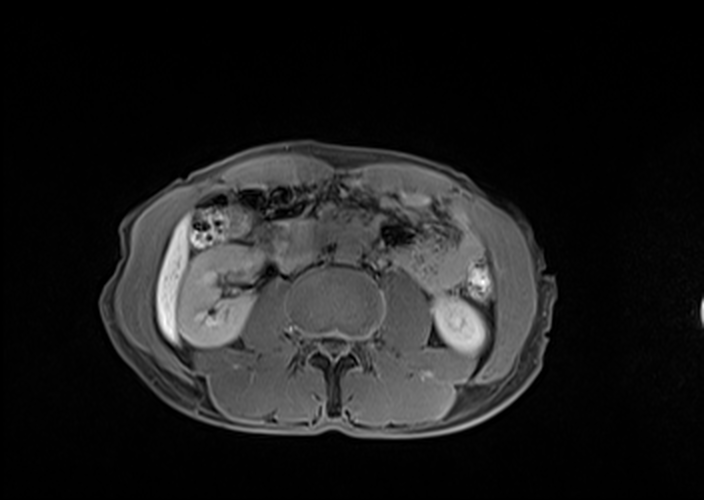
Liver MRI in the hepatobiliary phase after gadoxetic acid, transverse slice.
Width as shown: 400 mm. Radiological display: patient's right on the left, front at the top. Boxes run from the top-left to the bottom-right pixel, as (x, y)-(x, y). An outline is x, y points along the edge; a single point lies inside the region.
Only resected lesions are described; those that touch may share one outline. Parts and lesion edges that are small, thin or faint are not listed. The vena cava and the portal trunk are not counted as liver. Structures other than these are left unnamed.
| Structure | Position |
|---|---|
| liver | outline (184, 220) (187, 222) (185, 228) (187, 253) (185, 254) (185, 263) (179, 274) (177, 289) (175, 290) (175, 305) (173, 306) (175, 335) (168, 337) (162, 329) (160, 314) (158, 313) (158, 284) (160, 283) (160, 276) (164, 269) (164, 262) (174, 232) |
| right paraspinal muscle group | outline (278, 354) (285, 354) (297, 366) (298, 372) (307, 370) (323, 380) (325, 397) (315, 421) (286, 423) (279, 413) (270, 413) (267, 421) (240, 421) (230, 417) (216, 403) (212, 380) (234, 370) (253, 372) |
| left paraspinal muscle group | outline (380, 358) (393, 360) (412, 378) (447, 386) (453, 392) (453, 403) (445, 415) (417, 423) (358, 423) (350, 409) (346, 378) (352, 372) (373, 374) (376, 371) (374, 362) |
No lesion that was later resected is cut by this slice.